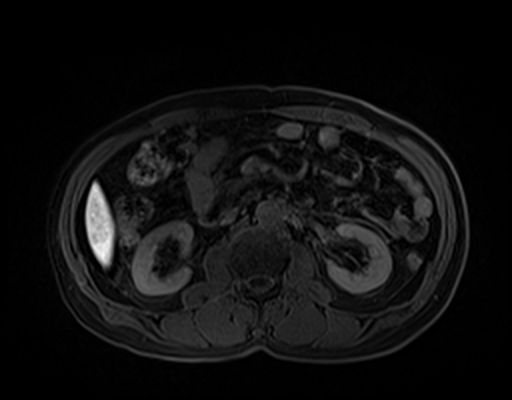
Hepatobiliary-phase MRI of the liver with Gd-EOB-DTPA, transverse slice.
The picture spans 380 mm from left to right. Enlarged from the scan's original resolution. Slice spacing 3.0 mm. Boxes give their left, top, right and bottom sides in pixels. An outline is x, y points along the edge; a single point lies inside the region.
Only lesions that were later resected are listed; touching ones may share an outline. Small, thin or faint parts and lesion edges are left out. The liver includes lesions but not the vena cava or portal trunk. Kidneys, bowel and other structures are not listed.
On this slice:
- Liver: left=86, top=186, right=113, bottom=263
- Right paraspinal muscle group (erector spinae): left=160, top=298, right=253, bottom=345
- Left paraspinal muscle group (erector spinae): left=266, top=296, right=357, bottom=349